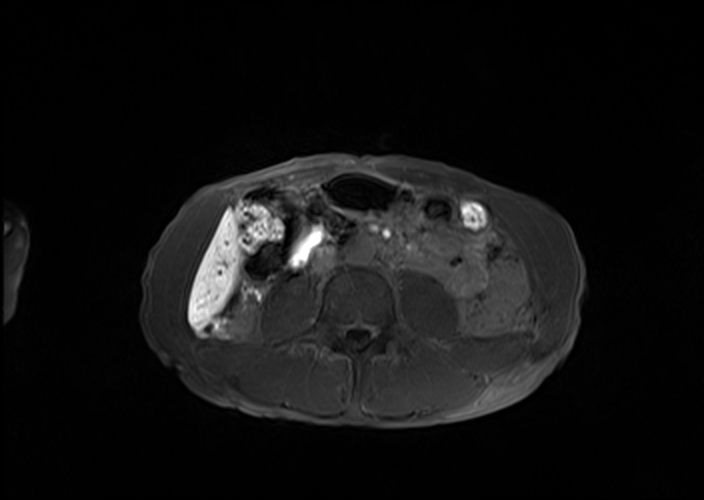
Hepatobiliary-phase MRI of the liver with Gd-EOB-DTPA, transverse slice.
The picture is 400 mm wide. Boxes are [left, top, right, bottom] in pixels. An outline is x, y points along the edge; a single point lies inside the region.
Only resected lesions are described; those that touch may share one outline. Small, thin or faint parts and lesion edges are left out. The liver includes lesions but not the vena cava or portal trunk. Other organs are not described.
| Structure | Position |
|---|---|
| liver | outline 226,210 231,210 239,248 231,293 219,306 211,321 205,327 196,329 190,323 188,311 190,292 198,268 208,253 210,242 |
| right paraspinal muscle group (erector spinae) | [238, 350, 351, 413] |
| left paraspinal muscle group (erector spinae) | (432, 381) |
This slice passes through no resected lesion.